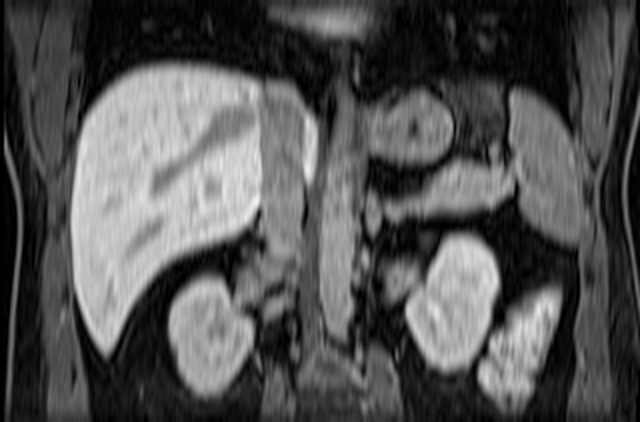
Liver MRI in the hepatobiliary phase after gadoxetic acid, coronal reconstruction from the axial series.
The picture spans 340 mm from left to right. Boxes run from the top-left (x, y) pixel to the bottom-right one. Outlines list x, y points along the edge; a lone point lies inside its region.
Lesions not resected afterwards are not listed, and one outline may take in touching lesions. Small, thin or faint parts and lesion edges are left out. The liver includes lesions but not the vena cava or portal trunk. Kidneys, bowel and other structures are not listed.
Liver: outline 139,66 214,66 217,73 240,73 243,79 253,80 259,93 259,202 240,230 215,236 212,243 193,243 190,250 179,250 161,263 129,304 113,347 99,348 74,281 72,199 78,153 88,113 109,86 116,86 127,73 136,73 and outline 305,119 312,119 313,120 315,130 317,133 317,143 315,146 315,169 312,177 305,177 304,176 304,120. The spleen lies at outline 513,92 534,92 565,126 581,192 581,222 570,250 556,236 539,230 522,209 528,166 522,163 518,146 510,143.
No resected lesion lies on this slice.